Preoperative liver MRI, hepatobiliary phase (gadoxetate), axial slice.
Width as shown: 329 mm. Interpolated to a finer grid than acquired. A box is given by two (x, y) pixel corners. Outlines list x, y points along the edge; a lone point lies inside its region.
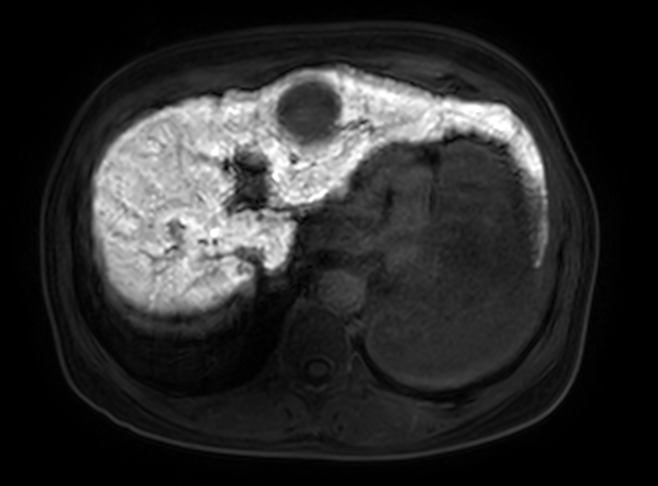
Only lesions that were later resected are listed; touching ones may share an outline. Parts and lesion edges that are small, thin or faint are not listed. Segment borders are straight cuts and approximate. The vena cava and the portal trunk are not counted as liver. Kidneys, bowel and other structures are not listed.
The liver is seen at outline (308, 68) (353, 68) (509, 110) (539, 150) (539, 269) (516, 158) (493, 137) (464, 135) (392, 145) (305, 217) (290, 211) (295, 237) (283, 269) (266, 271) (255, 247) (234, 249) (232, 258) (253, 266) (253, 281) (213, 307) (150, 315) (122, 299) (92, 253) (92, 180) (110, 144) (162, 106) (216, 88) (247, 94). The spleen is seen at outline (460, 142) (469, 142) (501, 162) (513, 182) (527, 247) (537, 268) (539, 303) (523, 341) (507, 359) (449, 383) (418, 381) (388, 369) (380, 361) (368, 337) (366, 320) (384, 296) (406, 279) (422, 232) (440, 209) (442, 158). The right paraspinal muscle group (erector spinae) lies at outline (252, 390) (261, 390) (268, 398) (276, 390) (293, 394) (307, 408) (305, 421) (290, 425) (281, 435) (236, 435) (212, 429) (196, 419) (206, 410). The left paraspinal muscle group (erector spinae) occupies outline (334, 394) (354, 398) (377, 394) (433, 412) (437, 414) (437, 423) (429, 433) (413, 439) (344, 441) (322, 425) (322, 404). Lesion: outline (304, 78) (329, 82) (339, 96) (339, 123) (335, 133) (325, 141) (300, 141) (288, 135) (280, 125) (280, 98) (290, 86), located in segment 2, 33 mm across on this slice, hypointense relative to the liver.